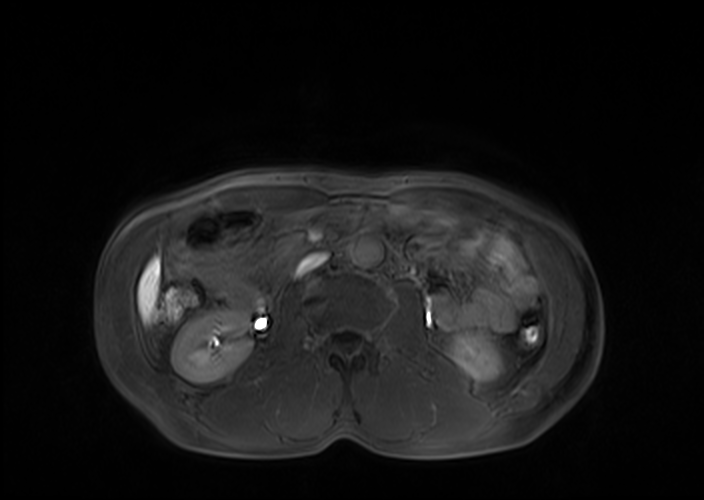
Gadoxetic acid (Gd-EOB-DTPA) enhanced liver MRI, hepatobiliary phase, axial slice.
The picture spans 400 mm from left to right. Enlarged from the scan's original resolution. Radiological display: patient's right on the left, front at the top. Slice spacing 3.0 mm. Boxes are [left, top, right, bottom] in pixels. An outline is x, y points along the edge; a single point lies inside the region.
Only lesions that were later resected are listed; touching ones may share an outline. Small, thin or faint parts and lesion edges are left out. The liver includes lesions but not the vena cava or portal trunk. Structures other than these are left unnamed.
On this slice:
- Liver: [138, 256, 159, 321]
- Right paraspinal musculature: (297, 402)
- Left paraspinal musculature: [354, 360, 485, 441]
No lesion that was later resected is cut by this slice.